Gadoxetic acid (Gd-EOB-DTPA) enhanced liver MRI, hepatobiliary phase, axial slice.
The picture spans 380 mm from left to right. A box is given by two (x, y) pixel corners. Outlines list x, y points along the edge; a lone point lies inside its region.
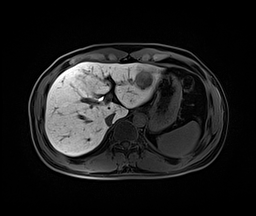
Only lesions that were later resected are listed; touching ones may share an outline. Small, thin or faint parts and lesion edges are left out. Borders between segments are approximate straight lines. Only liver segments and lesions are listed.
{"segment I": "outline (111, 101) (118, 105) (120, 105) (123, 108) (127, 110) (127, 113) (123, 117) (118, 118) (112, 123) (112, 121) (115, 117) (115, 115) (113, 113) (109, 113) (108, 111) (109, 110) (109, 102)", "segment III": "outline (131, 63) (154, 65) (163, 68) (164, 70) (158, 79) (148, 100) (140, 105) (128, 107) (121, 104) (116, 96) (116, 82) (110, 75) (109, 64)", "segment IV": "outline (85, 62) (93, 62) (109, 65) (109, 75) (107, 75) (104, 78) (104, 80) (108, 81) (110, 83) (111, 88) (107, 93) (101, 95) (108, 103) (65, 72) (68, 69)", "segment VII": "outline (45, 116) (105, 119) (107, 127) (99, 143) (91, 150) (78, 155) (69, 155) (63, 153) (54, 146) (48, 138) (45, 130)", "segment VIII": "outline (63, 72) (108, 104) (108, 114) (105, 118) (45, 115) (48, 93) (51, 85)", "focal liver lesion": "outline (142, 70) (144, 70) (146, 72) (149, 72) (153, 78) (151, 84) (144, 89) (138, 87) (135, 82) (135, 78) (137, 74); located in segment III; longest diameter 30 mm here; hypointense to the surrounding liver"}